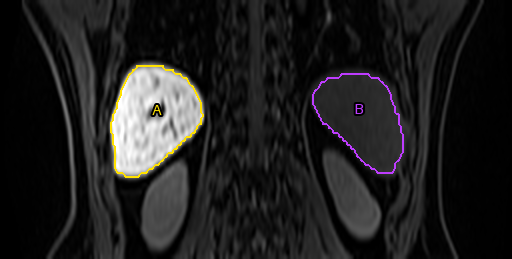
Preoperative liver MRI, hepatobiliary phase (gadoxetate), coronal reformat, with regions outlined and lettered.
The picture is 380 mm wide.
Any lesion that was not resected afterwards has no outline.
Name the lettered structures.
A: liver
B: spleen